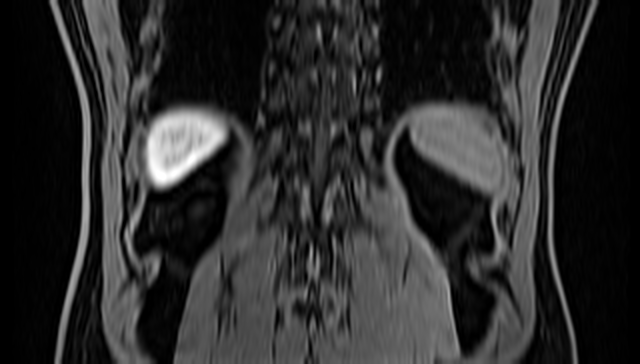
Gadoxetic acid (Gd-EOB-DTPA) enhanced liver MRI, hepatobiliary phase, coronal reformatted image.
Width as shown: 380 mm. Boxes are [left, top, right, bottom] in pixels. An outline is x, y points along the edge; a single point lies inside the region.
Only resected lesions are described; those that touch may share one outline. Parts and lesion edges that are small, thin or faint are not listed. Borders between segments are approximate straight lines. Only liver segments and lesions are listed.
Segment VI (right posterior section, inferior): outline 150,162 195,162 195,165 176,181 169,181 166,186 161,186 154,180. Segment VII (right posterior section, superior): outline 167,111 206,111 219,122 223,132 221,140 200,161 149,161 148,137 154,122.
This slice passes through no resected lesion.